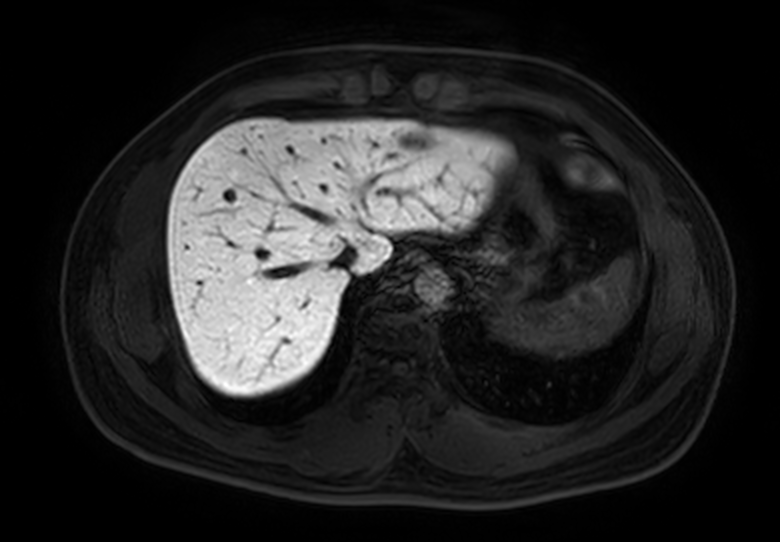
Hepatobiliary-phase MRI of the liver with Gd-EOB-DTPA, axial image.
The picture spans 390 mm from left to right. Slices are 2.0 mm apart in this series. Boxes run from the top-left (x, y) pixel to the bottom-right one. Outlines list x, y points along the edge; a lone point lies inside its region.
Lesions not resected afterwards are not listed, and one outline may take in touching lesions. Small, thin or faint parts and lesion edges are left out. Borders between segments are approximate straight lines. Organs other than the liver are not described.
On this slice:
- Segment I: (344, 234) to (391, 273)
- Segment II: (320, 118) to (515, 241)
- Segment IV: outline 248,118 276,122 319,120 325,223 208,143 234,122
- Segment VII: outline 334,258 337,261 331,267 343,270 349,283 335,308 323,347 291,377 263,389 232,391 212,385 192,367 182,351 170,297 172,288
- Segment VIII: outline 206,142 349,240 351,243 343,248 341,257 168,289 166,242 174,178 184,162
- Lesion: (400, 132) to (433, 151); lying in segment II; measuring 17 mm on this slice; hypointense relative to the liver